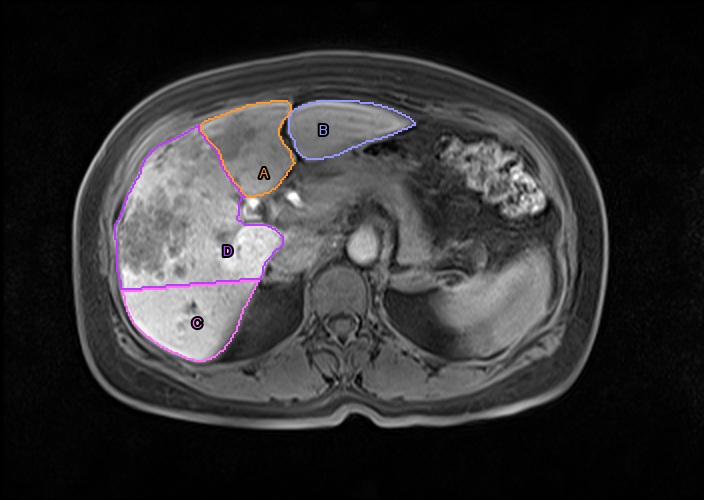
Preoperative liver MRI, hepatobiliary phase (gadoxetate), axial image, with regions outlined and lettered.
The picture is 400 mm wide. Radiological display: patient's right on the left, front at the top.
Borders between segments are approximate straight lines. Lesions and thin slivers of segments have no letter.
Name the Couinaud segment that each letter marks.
A: Couinaud segment IV
B: Couinaud segment III
C: Couinaud segment VI
D: Couinaud segment V